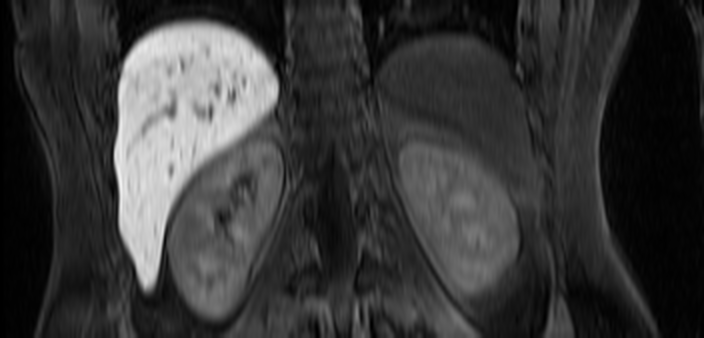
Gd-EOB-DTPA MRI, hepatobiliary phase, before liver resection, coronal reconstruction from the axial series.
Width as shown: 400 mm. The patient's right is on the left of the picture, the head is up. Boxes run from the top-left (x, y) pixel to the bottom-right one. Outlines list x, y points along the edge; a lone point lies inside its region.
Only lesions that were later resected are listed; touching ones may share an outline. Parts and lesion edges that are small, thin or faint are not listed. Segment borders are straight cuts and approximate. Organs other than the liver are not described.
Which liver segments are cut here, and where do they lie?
Segment VI: (152, 163). Segment VII lies at (192, 73).
No lesion that was later resected is cut by this slice.